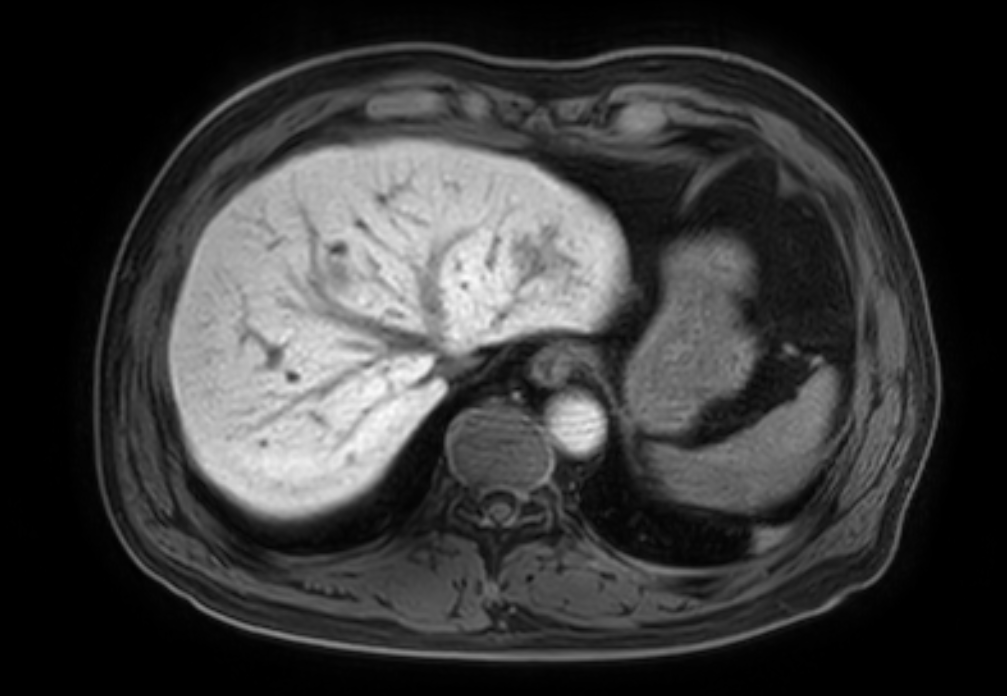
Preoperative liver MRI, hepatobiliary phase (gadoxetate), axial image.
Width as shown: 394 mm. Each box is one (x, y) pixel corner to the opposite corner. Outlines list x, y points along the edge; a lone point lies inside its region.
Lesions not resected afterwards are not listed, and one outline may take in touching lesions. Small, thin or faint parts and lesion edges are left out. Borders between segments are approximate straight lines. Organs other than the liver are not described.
{"segment II": "outline 397,138 529,157 603,200 615,211 626,241 630,289 592,333 553,326 489,345 478,343 464,354 451,351 441,343 346,149", "segment IV": "outline 333,148 345,148 348,154 441,344 437,359 196,244 221,208 259,173 265,169 268,173 295,156", "segment VII": "outline 437,385 442,387 440,393 402,435 392,456 365,482 327,502 293,511 259,507 216,485 196,464", "segment VIII": "outline 196,245 437,360 431,376 439,384 194,464 174,403 166,346 178,286"}